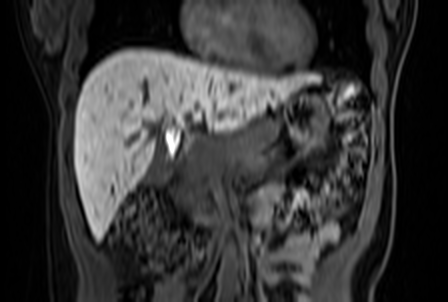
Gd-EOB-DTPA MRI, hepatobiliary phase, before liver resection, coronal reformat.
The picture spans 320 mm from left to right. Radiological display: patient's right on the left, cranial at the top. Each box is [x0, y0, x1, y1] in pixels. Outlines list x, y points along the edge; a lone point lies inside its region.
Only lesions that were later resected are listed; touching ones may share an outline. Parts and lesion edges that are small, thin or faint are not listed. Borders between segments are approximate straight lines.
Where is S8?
Outline 117,50 165,51 163,57 169,68 165,89 165,116 76,116 80,93 90,72.
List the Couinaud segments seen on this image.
S2, S3, S4, S5 and S8.
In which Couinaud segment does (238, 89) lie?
S2.
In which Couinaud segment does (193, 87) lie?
S4.
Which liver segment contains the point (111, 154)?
S5.